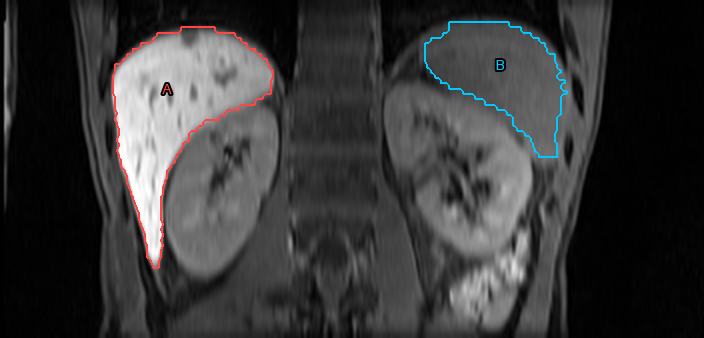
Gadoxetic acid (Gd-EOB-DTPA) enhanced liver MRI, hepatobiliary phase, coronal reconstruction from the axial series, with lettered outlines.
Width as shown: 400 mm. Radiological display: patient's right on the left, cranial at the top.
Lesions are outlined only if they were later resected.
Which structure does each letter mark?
A: liver
B: spleen